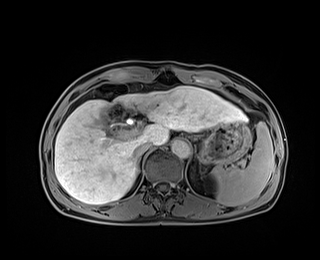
Gd-EOB-DTPA MRI, hepatobiliary phase, before liver resection, axial slice.
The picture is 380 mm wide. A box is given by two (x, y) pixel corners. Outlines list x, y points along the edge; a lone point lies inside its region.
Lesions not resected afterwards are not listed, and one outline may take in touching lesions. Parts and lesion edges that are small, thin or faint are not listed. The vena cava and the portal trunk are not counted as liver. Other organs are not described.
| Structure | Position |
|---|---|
| liver | outline (178, 85) (215, 93) (242, 110) (248, 121) (219, 123) (196, 132) (170, 129) (168, 140) (162, 144) (153, 145) (148, 140) (135, 145) (131, 160) (137, 168) (137, 176) (130, 189) (118, 199) (86, 203) (62, 187) (55, 174) (55, 141) (65, 121) (78, 107) (91, 100) (111, 102) (125, 94) (165, 91) |
| spleen | outline (261, 123) (265, 126) (271, 145) (271, 166) (267, 177) (253, 198) (240, 203) (227, 203) (220, 201) (218, 197) (224, 185) (227, 174) (234, 171) (240, 171) (241, 169) (244, 170) (249, 165) (258, 137) (257, 127) |